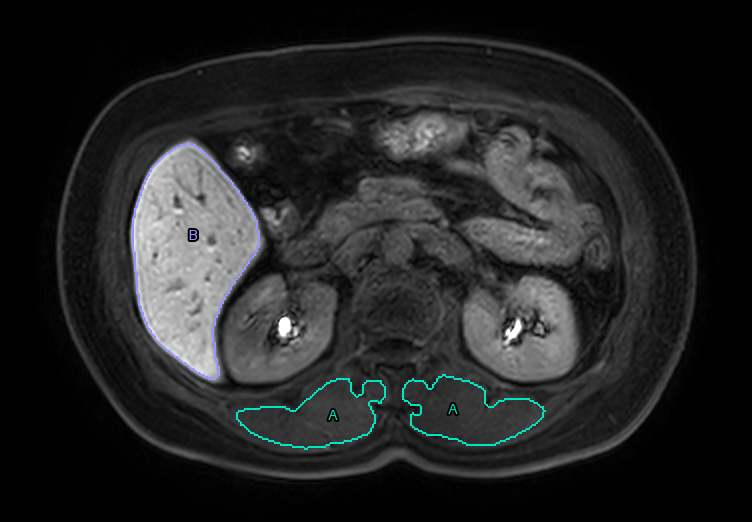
Hepatobiliary-phase MRI of the liver with Gd-EOB-DTPA, axial image, with lettered outlines.
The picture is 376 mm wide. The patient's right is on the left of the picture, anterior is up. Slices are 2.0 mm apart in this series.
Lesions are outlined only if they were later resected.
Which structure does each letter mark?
A: back muscle group (paraspinal)
B: liver